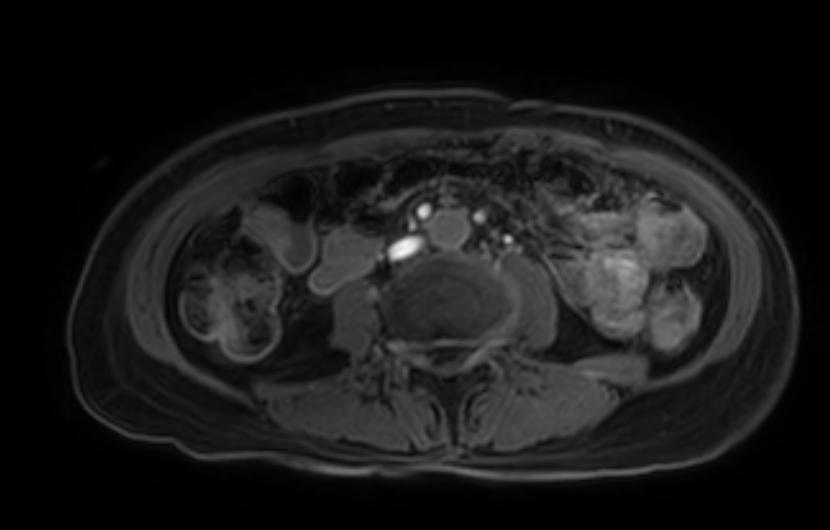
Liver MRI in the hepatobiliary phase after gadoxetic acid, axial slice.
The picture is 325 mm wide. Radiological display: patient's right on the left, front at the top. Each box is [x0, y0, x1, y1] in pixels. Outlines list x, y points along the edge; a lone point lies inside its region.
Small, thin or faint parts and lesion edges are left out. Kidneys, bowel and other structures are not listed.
{"right back muscle group (paraspinal)": "outline 316,396 349,396 391,414 392,401 415,403 425,420 421,447 411,440 408,449 397,451 346,435 309,435 279,424 264,408", "left back muscle group (paraspinal)": "outline 550,373 605,390 607,410 573,432 527,447 497,450 492,439 468,445 470,408 479,397 488,393 535,397"}